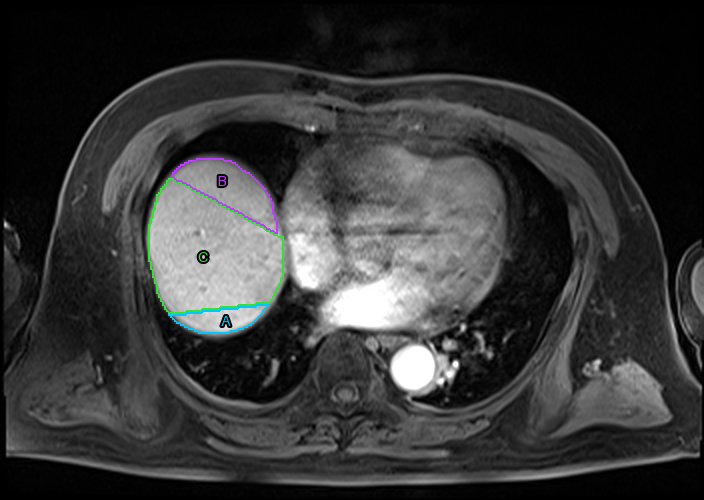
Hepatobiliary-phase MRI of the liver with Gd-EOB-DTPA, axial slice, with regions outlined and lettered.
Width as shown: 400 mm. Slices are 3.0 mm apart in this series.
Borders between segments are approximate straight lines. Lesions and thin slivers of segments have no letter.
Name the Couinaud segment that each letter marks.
A: segment VII
B: segment IV
C: segment VIII